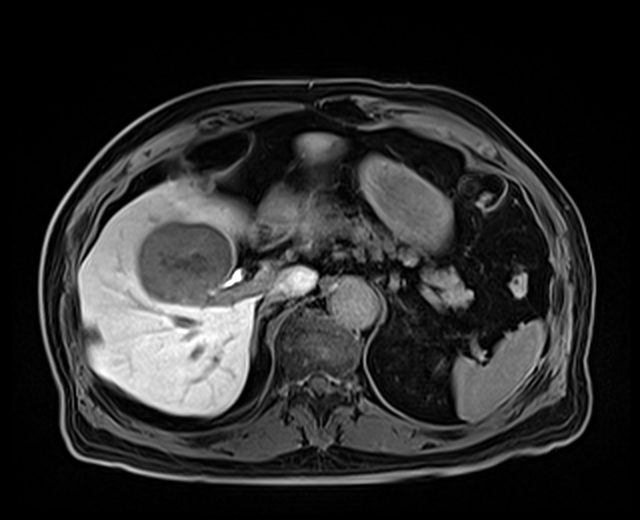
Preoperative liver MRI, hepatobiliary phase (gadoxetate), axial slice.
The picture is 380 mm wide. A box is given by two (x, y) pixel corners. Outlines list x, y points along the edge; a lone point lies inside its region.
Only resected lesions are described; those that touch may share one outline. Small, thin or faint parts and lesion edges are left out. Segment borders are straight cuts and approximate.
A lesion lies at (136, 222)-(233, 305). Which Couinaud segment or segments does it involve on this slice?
S5.
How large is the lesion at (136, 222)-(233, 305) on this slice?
About 60 mm.
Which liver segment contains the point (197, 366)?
S6.
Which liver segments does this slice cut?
S1, S4, S5 and S6.
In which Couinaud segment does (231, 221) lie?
S4.
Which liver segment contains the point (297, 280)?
S1.
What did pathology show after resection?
Hepatocellular carcinoma.